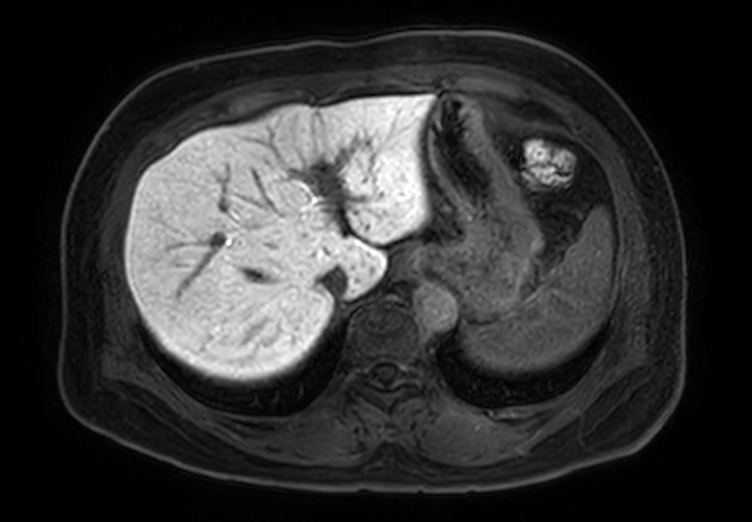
Liver MRI in the hepatobiliary phase after gadoxetic acid, axial image.
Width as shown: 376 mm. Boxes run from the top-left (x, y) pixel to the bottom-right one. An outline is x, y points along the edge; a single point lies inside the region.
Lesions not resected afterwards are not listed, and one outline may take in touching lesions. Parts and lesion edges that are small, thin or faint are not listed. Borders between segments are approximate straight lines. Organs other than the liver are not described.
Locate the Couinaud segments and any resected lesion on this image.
Segment 1 is seen at outline 336,232 357,236 377,246 385,254 383,275 367,291 355,297 350,297 346,291 346,274 339,267 330,267 326,261 326,240. Segment 3 occupies outline 382,96 429,96 431,101 417,130 423,217 405,233 374,245 352,231 346,213 348,190 340,168 322,157 316,110. Segment 4 is seen at outline 284,106 315,108 321,157 305,170 303,179 339,228 325,240 325,259 202,133 253,122. Segment 7 occupies outline 126,268 311,278 329,292 333,305 319,335 297,361 261,377 224,377 184,361 158,339 136,303. Segment 8 is seen at outline 196,134 203,134 327,262 329,269 319,279 126,267 126,232 140,178 152,164.